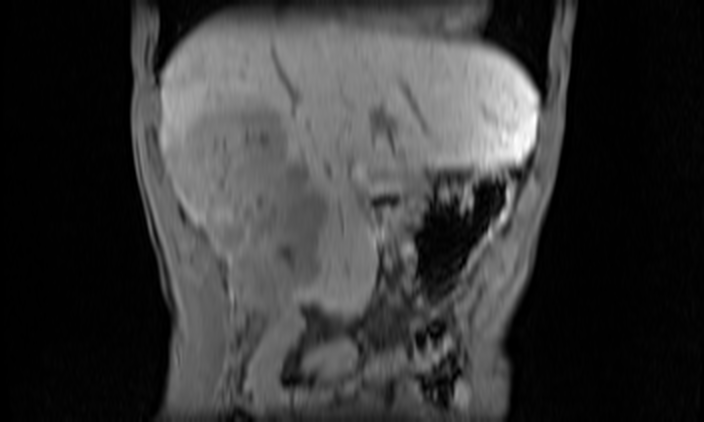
Hepatobiliary-phase MRI of the liver with Gd-EOB-DTPA, coronal reformatted image.
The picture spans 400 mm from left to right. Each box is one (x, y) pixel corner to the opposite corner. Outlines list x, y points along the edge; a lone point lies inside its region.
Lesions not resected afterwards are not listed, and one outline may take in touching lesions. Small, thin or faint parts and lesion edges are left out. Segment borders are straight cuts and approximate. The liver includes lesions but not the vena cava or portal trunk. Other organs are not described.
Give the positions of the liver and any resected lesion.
The liver is seen at (160, 11) to (539, 315). The lesion occupies (166, 106) to (331, 310) and (192, 63) to (209, 78), in segment V, extending into segments IV and VI, 124 mm across on this slice (largest piece).